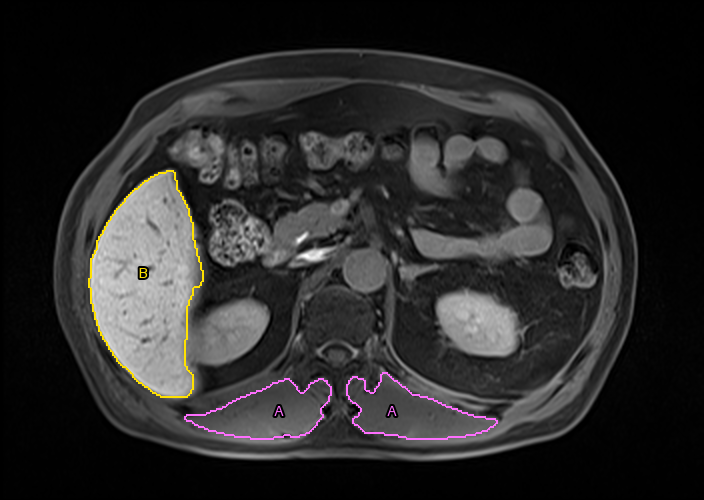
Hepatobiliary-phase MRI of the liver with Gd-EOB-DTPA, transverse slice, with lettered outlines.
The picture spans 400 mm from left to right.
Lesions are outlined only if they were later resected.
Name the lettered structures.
A: paraspinal muscle group (erector spinae)
B: liver